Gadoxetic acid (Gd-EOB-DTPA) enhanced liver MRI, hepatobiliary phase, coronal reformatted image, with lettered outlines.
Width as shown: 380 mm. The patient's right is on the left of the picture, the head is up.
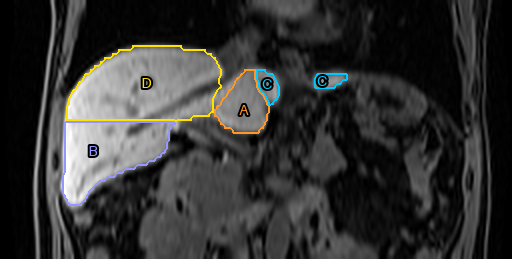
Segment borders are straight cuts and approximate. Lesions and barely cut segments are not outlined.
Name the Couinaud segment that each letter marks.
A: Couinaud segment I
B: Couinaud segment V
C: Couinaud segment II
D: Couinaud segment VIII